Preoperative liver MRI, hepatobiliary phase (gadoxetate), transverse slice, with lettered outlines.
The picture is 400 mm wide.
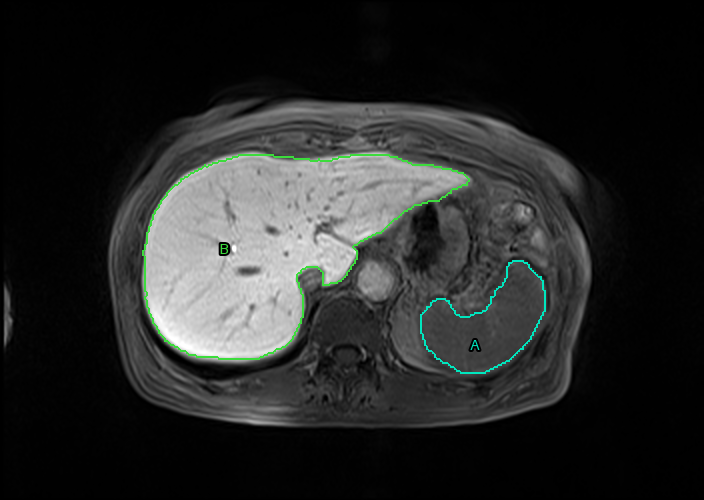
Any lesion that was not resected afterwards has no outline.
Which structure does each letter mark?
A: spleen
B: liver